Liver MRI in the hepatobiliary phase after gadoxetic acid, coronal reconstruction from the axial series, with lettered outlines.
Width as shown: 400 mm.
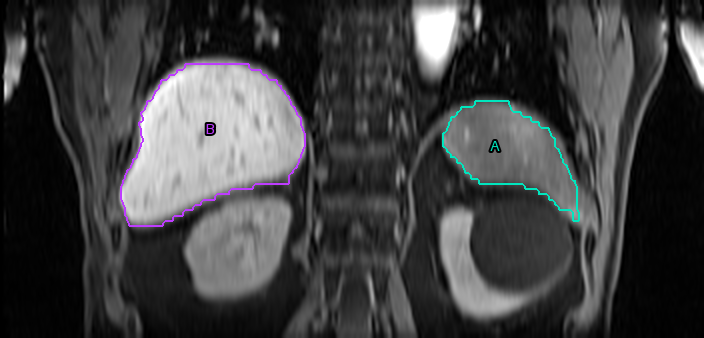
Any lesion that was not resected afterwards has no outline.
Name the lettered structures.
A: spleen
B: liver